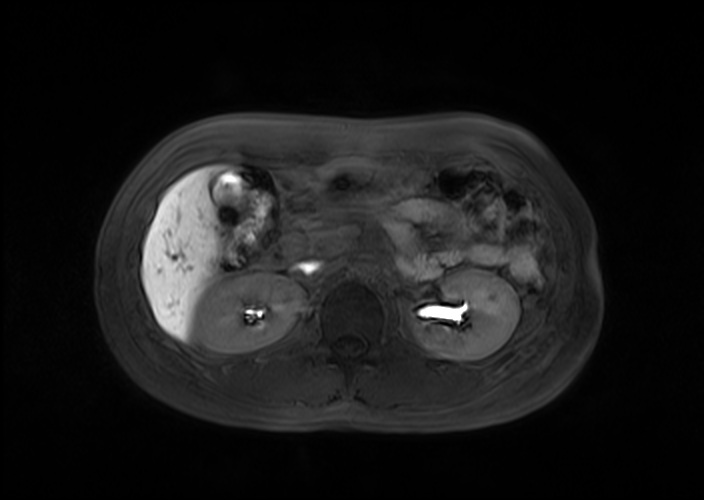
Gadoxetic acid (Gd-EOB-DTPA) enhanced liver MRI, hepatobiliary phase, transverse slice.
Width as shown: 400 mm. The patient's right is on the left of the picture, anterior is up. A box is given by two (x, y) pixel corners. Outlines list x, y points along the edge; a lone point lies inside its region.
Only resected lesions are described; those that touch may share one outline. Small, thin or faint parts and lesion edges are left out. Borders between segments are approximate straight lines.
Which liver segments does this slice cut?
S5 and S6.
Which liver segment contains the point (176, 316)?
S6.
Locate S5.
(142, 166)-(223, 309).
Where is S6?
Outline (202, 284) (209, 284) (209, 287) (195, 302) (193, 325) (189, 332) (189, 339) (187, 341) (178, 341) (175, 337) (168, 335) (158, 323) (154, 315) (154, 306) (163, 304) (176, 296) (181, 296).
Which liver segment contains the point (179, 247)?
S5.